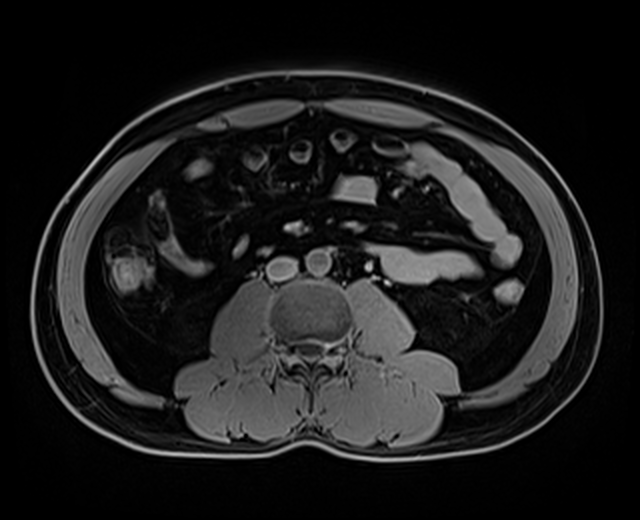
Gd-EOB-DTPA MRI, hepatobiliary phase, before liver resection, axial image.
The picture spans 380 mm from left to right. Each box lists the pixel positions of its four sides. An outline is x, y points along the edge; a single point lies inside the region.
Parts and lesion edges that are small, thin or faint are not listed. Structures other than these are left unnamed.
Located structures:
- Right paraspinal muscle group: left=188, top=374, right=307, bottom=439
- Left paraspinal muscle group: left=318, top=374, right=439, bottom=443